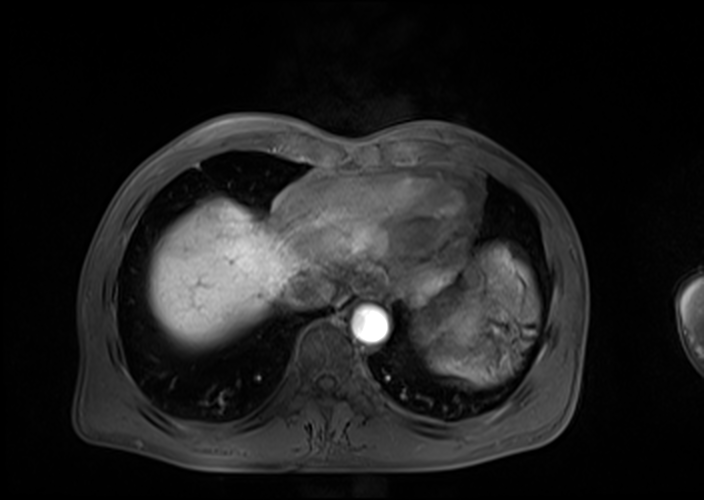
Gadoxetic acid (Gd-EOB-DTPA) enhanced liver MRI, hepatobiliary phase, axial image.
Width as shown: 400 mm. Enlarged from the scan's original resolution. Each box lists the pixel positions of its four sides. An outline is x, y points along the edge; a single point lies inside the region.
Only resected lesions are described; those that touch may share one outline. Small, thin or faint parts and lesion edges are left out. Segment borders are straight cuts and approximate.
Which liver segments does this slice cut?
S2, S4, S7 and S8.
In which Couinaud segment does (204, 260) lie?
S8.
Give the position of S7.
Outline (188, 306) (263, 306) (263, 309) (253, 321) (213, 343) (190, 345) (174, 337) (156, 313) (156, 308).
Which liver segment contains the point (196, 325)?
S7.
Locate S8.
Outline (208, 202) (287, 277) (265, 305) (154, 307) (150, 276) (160, 240) (176, 222).